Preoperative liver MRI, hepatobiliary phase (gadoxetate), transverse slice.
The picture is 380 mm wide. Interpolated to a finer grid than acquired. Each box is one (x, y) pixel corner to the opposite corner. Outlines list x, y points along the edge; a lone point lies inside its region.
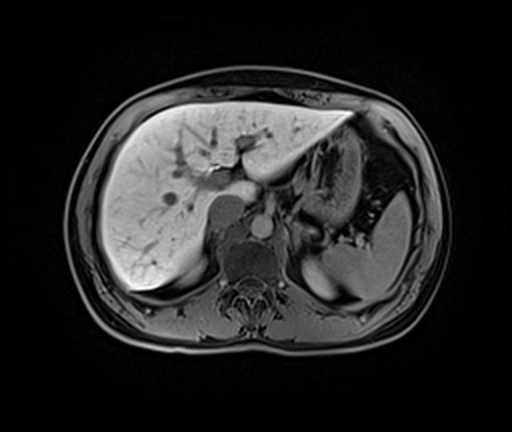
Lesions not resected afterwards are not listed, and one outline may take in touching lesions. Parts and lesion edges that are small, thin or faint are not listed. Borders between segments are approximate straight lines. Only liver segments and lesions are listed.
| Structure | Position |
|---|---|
| Couinaud segment I | (244, 189) |
| Couinaud segment III | (282, 132) |
| Couinaud segment IV | (218, 126) |
| Couinaud segment VII | (149, 238) |
| Couinaud segment VIII | (149, 164) |
This slice passes through no resected lesion.